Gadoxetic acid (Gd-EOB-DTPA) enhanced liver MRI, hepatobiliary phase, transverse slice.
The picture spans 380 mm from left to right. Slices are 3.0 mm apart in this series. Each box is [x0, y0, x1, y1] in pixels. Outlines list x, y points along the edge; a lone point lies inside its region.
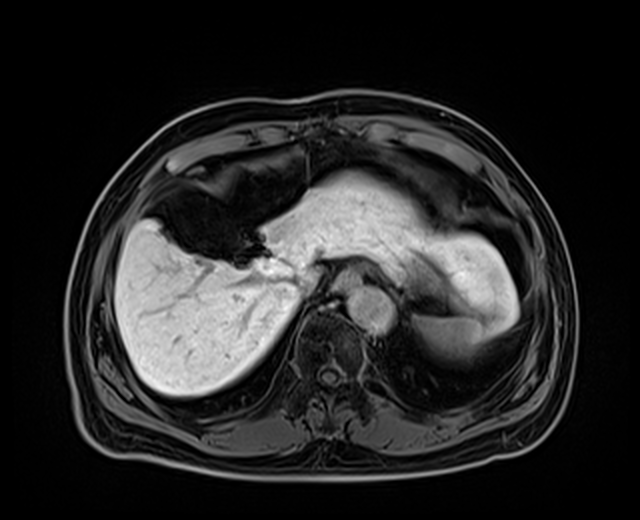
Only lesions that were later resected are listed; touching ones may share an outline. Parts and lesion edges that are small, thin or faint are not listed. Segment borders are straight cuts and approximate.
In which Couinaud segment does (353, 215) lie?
Couinaud segment II.
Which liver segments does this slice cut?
Couinaud segments II, IV, VII and VIII.